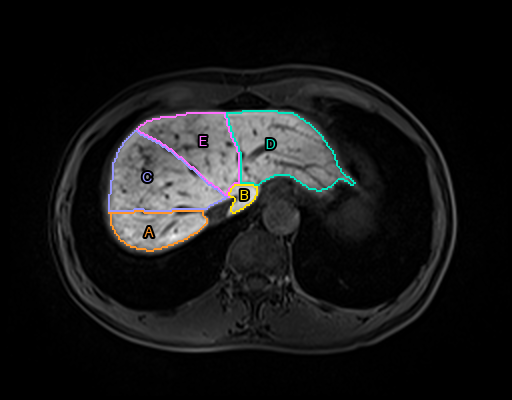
Gd-EOB-DTPA MRI, hepatobiliary phase, before liver resection, axial slice, with lettered outlines.
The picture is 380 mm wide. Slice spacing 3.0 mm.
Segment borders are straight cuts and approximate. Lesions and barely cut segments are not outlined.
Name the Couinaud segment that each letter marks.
A: segment 7
B: segment 1
C: segment 8
D: segment 2
E: segment 4